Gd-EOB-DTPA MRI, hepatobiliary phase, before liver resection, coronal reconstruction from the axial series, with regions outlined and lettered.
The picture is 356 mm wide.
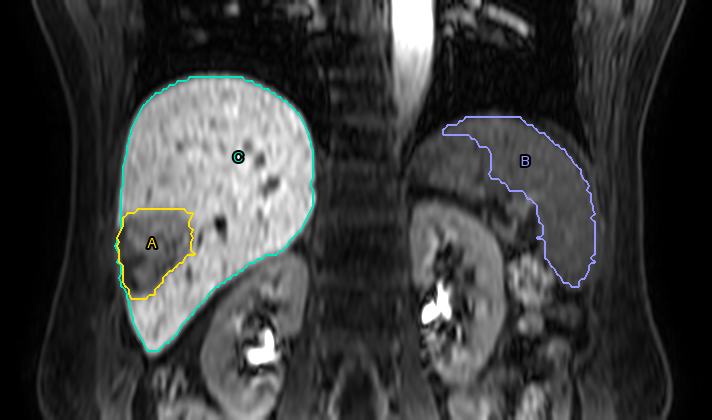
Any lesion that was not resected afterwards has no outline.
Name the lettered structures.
A: focal liver lesion (later resected)
B: spleen
C: liver